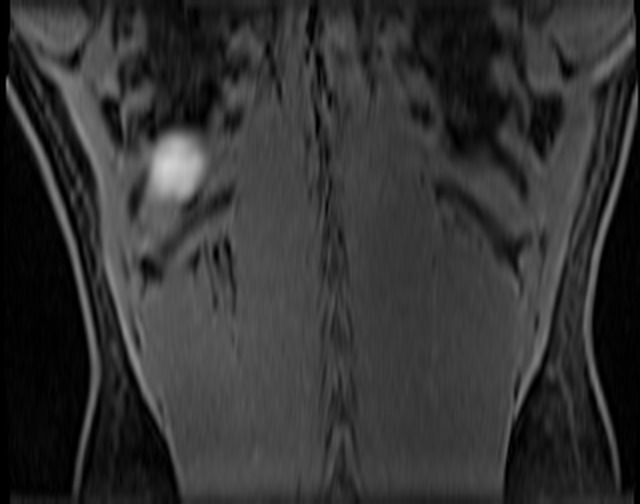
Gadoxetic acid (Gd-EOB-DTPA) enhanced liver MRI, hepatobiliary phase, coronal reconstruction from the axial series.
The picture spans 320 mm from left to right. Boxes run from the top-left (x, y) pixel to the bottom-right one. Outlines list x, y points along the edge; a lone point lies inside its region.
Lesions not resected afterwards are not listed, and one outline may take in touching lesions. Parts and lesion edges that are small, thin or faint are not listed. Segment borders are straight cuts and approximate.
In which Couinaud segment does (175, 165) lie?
Segment VII (right posterior section, superior).
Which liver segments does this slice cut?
Segment VII.
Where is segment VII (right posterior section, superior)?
(175, 165).